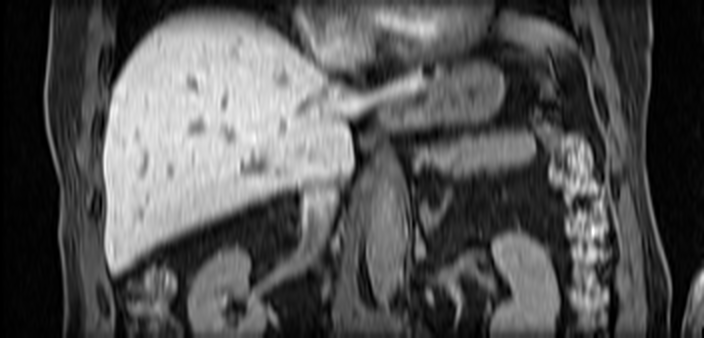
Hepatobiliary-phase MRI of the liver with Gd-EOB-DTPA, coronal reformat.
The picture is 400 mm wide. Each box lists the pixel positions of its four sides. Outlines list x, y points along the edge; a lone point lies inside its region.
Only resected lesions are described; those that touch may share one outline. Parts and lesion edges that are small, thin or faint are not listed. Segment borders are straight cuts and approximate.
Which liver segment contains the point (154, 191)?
Segment V.
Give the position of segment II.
Outline (421, 58) (436, 58) (441, 70) (440, 78) (429, 80) (428, 89) (403, 94) (400, 99) (375, 99) (353, 120) (324, 110) (330, 85) (339, 85) (345, 95) (376, 95) (393, 79) (410, 74).
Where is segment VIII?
Outline (180, 11) (247, 11) (260, 26) (275, 33) (273, 56) (283, 83) (289, 85) (293, 98) (301, 101) (293, 122) (297, 132) (301, 127) (296, 142) (104, 142) (112, 91) (124, 64) (145, 37).
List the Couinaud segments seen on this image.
Segments I, II, IV, V and VIII.